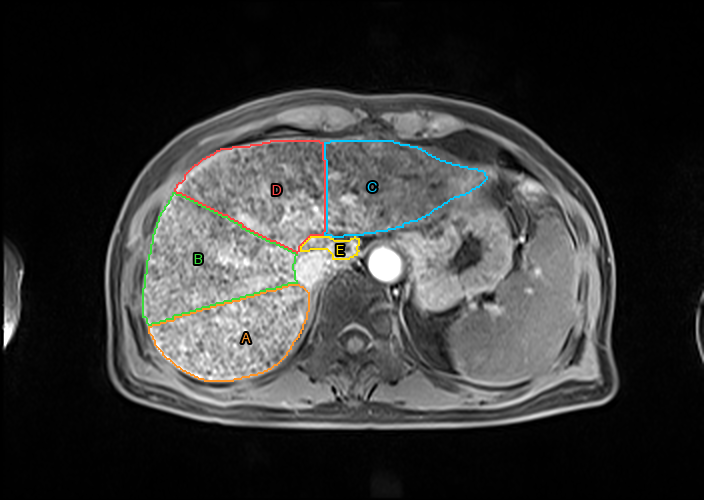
Preoperative liver MRI, hepatobiliary phase (gadoxetate), axial slice, with lettered outlines.
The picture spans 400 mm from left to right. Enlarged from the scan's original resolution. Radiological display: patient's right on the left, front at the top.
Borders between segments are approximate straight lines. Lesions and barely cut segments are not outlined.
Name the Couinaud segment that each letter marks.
A: segment 7
B: segment 8
C: segment 2
D: segment 4
E: segment 1